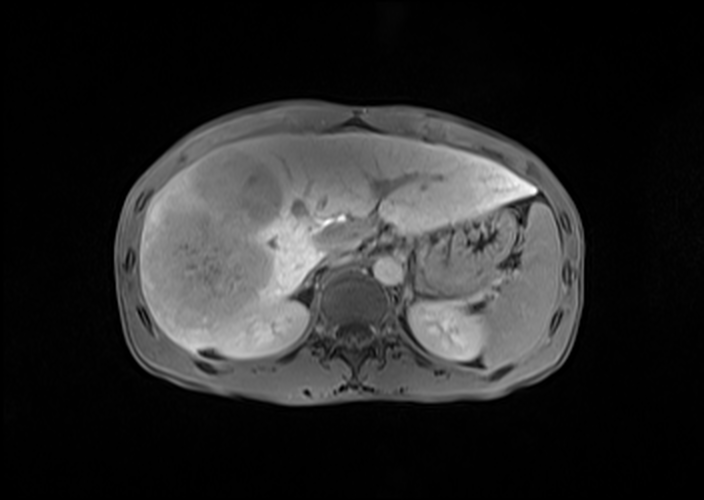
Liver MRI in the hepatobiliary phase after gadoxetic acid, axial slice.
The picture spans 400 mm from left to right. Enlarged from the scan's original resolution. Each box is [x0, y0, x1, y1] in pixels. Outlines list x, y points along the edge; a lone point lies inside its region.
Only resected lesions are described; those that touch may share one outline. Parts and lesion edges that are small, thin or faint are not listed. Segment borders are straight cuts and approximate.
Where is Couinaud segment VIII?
Outline 252,136 261,138 281,171 323,224 323,257 316,259 298,251 209,197 179,181 170,181 178,170 202,156.
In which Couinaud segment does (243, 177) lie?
Couinaud segment VIII.
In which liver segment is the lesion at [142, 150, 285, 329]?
Couinaud segment VII with extension into Couinaud segment VIII.
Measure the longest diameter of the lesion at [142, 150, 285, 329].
About 109 mm.
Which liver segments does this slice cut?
Couinaud segments III, IV, VII and VIII.
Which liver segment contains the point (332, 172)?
Couinaud segment IV.